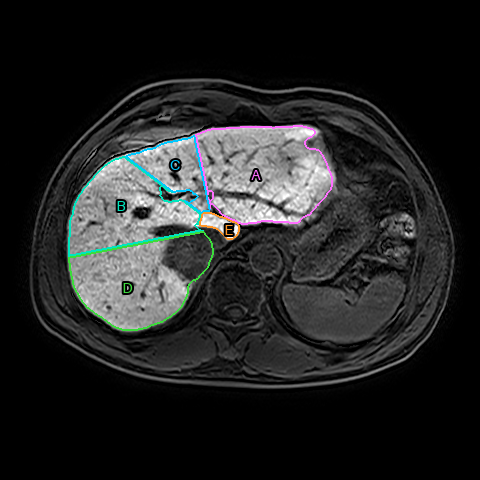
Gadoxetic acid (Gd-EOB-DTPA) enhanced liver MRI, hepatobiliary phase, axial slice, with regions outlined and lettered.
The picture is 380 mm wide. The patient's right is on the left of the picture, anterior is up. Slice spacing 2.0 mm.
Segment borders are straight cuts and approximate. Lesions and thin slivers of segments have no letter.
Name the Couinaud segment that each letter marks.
A: S2
B: S8
C: S4
D: S7
E: S1